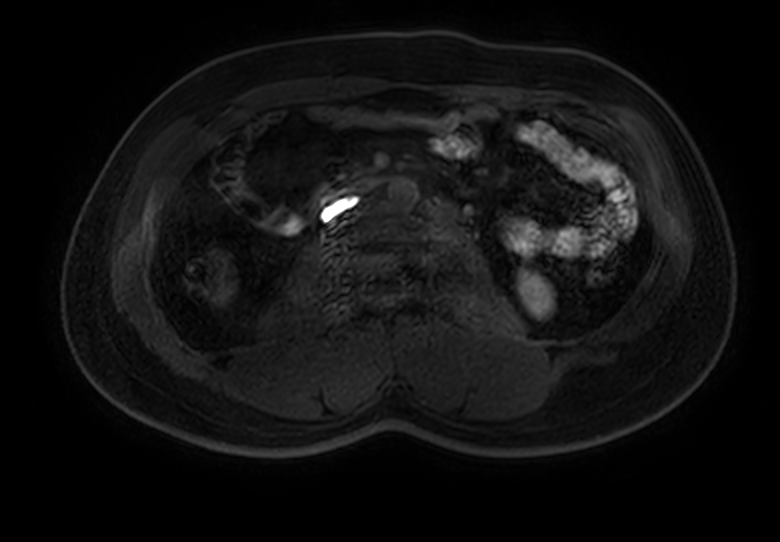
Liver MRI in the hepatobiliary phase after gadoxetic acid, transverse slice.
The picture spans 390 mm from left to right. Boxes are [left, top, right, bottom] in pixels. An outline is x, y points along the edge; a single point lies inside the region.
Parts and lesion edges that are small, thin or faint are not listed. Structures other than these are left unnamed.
Right paraspinal muscle group (erector spinae): [226, 322, 389, 417]. The left paraspinal muscle group (erector spinae) is seen at [400, 314, 549, 417].